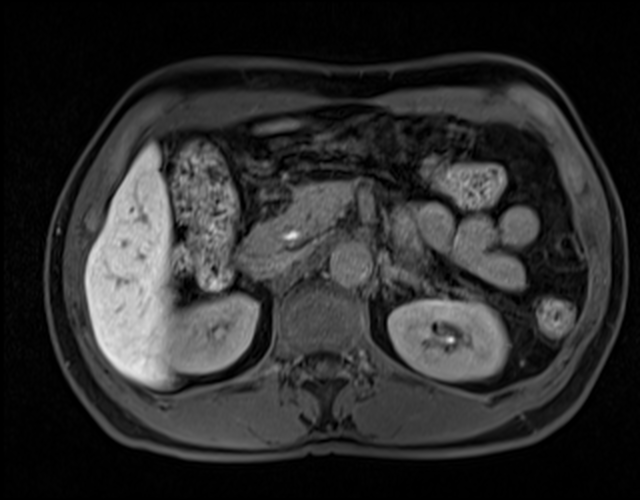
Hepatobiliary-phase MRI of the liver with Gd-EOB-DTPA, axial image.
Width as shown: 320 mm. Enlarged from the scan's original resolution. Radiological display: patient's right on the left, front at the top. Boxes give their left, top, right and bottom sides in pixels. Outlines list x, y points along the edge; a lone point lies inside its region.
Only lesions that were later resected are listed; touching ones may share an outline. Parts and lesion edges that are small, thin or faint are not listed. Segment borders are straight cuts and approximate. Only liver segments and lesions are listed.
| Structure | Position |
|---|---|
| Couinaud segment V | left=86, top=144, right=173, bottom=279 |
| Couinaud segment VI | left=86, top=280, right=175, bottom=389 |
No lesion that was later resected is cut by this slice.